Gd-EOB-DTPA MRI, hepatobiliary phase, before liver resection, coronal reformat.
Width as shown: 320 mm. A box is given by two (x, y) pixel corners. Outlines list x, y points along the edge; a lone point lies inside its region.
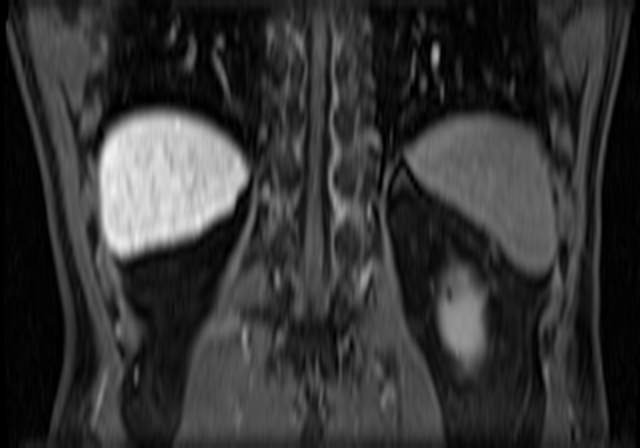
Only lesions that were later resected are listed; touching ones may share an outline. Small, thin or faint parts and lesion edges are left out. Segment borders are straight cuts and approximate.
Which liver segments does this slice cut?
Segments 6 and 7.
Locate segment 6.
Outline (102, 189) (237, 189) (237, 194) (227, 215) (217, 216) (214, 223) (209, 223) (194, 244) (171, 244) (168, 251) (139, 251) (136, 258) (117, 258) (106, 243) (100, 222).
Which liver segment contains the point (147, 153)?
Segment 7.
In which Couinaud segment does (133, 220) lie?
Segment 6.